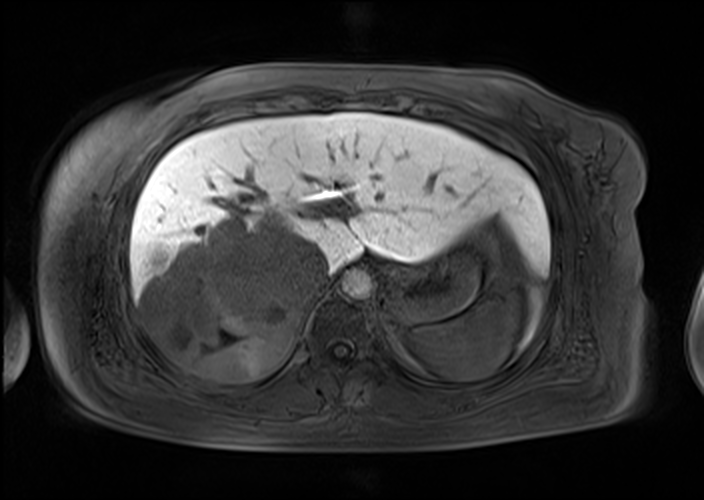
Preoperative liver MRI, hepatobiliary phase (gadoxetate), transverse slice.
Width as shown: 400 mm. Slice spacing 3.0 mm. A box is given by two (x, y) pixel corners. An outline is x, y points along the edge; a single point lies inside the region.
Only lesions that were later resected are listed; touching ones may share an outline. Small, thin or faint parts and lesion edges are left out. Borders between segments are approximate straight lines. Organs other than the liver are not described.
Couinaud segment I is seen at outline (310, 218) (339, 218) (345, 222) (363, 246) (361, 255) (330, 271) (324, 250) (315, 241) (300, 235) (302, 222). Couinaud segment II: (344, 112)-(551, 277). Couinaud segment IV: outline (330, 112) (343, 112) (347, 189) (334, 185) (327, 193) (312, 199) (305, 206) (299, 231) (192, 135) (244, 118). Couinaud segment VII lies at (128, 220)-(317, 381). Couinaud segment VIII lies at outline (190, 134) (283, 216) (299, 232) (297, 239) (301, 243) (290, 245) (134, 221) (132, 208) (154, 168). The focal liver lesion lies at (134, 212)-(317, 381), in Couinaud segment VII, 104 mm across on this slice, hypointense relative to the liver.